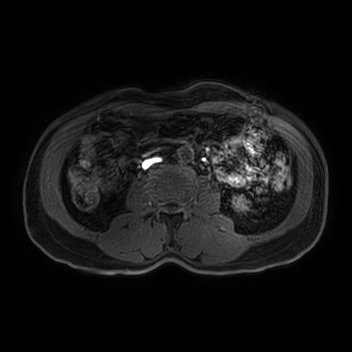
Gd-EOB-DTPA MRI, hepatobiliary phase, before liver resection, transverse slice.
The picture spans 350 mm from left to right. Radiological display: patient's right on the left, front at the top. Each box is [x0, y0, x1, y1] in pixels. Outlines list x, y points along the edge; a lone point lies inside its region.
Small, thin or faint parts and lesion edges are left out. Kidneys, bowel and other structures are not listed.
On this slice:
- Right paraspinal muscle group (erector spinae): outline 151,217 153,227 156,221 164,222 167,227 167,236 160,251 153,257 144,255 142,260 135,261 110,253 100,246 99,240 104,235 129,229 133,221 139,218 146,221
- Left paraspinal muscle group (erector spinae): outline 194,217 204,222 212,221 216,228 224,233 245,237 248,240 246,248 237,258 225,262 203,261 202,251 190,257 180,246 178,229 182,223 188,222